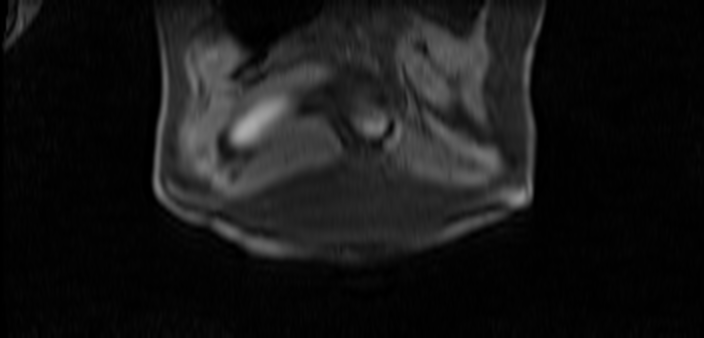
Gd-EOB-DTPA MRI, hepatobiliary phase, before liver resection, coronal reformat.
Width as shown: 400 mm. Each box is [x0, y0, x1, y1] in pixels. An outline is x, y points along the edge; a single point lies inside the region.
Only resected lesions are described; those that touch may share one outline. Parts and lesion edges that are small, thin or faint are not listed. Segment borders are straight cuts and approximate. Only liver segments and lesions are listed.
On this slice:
- Segment 4: (254, 124)